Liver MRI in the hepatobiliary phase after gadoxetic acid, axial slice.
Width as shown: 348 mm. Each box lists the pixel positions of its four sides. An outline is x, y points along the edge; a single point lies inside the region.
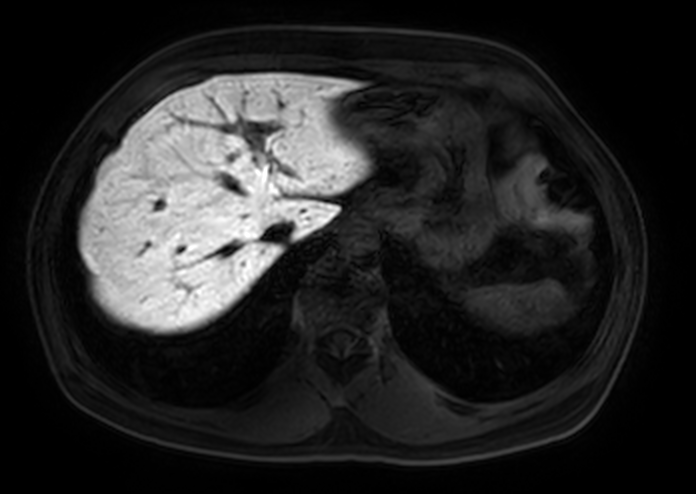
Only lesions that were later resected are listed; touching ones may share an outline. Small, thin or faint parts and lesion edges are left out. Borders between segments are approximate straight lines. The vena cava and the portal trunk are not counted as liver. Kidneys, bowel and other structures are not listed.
The liver occupies left=78, top=74, right=375, bottom=331. Spleen: left=464, top=276, right=565, bottom=329.
No lesion that was later resected is cut by this slice.